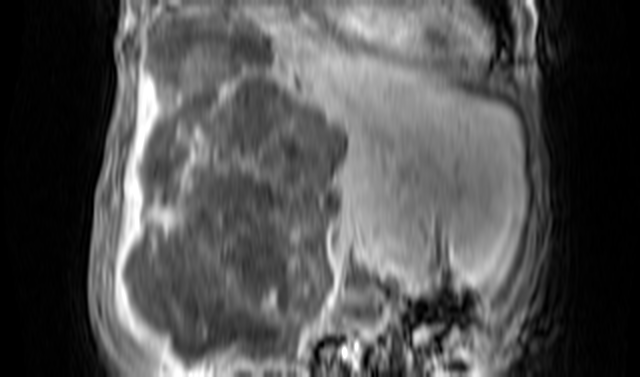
Preoperative liver MRI, hepatobiliary phase (gadoxetate), coronal reconstruction from the axial series.
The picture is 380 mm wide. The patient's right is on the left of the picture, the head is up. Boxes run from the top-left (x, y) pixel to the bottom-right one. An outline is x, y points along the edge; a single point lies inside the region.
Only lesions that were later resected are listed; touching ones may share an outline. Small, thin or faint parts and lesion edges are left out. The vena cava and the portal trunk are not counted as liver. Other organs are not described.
{"liver": "(112, 0) to (529, 376)", "hepatic lesion": "(122, 0) to (349, 376); measuring 234 mm on this slice; darker than the surrounding parenchyma"}